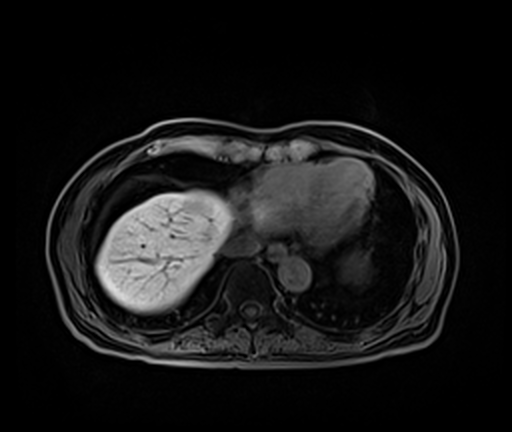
Gd-EOB-DTPA MRI, hepatobiliary phase, before liver resection, transverse slice.
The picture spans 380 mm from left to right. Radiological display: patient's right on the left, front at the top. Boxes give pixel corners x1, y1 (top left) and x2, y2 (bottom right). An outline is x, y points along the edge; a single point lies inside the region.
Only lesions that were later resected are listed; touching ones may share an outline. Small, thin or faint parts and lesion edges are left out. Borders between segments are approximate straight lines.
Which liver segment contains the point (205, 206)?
Segment IV (left medial section).
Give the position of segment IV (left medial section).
Outline 192,190 211,192 227,206 231,214 231,223 225,237 162,195 183,194.
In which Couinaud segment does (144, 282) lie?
Segment VII (right posterior section, superior).
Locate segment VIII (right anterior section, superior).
Outline 160,194 223,236 221,245 213,253 100,253 110,228 118,218.
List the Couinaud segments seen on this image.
Segments IV, VII and VIII.
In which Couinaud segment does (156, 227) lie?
Segment VIII (right anterior section, superior).
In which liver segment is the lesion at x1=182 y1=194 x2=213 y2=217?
Segment IV.